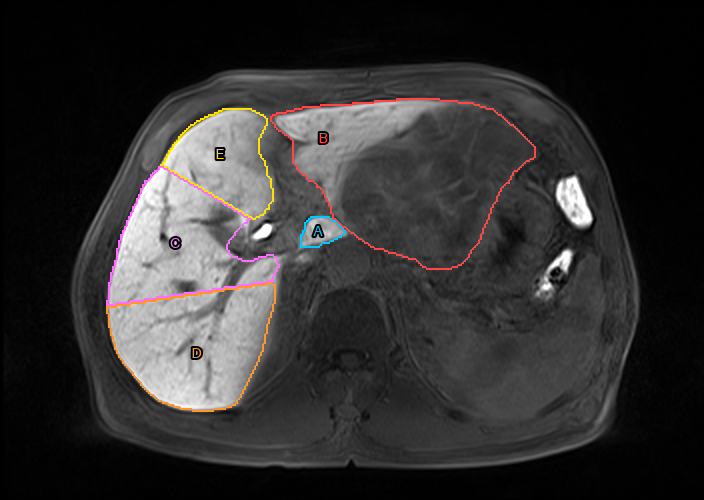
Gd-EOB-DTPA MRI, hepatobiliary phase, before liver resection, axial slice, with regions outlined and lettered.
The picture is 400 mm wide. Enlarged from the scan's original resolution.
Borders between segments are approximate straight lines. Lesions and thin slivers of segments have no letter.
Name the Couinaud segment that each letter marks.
A: segment 1
B: segment 3
C: segment 5
D: segment 6
E: segment 4